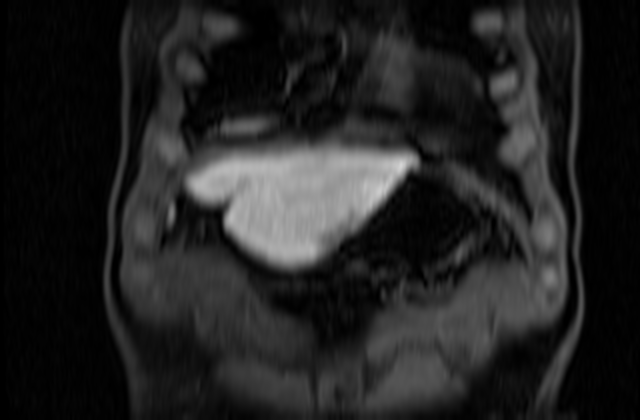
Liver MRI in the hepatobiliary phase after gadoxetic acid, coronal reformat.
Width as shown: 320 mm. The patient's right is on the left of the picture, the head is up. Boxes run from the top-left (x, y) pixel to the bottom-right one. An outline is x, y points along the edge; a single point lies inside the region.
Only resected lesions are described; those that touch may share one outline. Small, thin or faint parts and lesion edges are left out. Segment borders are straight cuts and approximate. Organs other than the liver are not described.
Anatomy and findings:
- S2: outline 323,140 362,140 365,147 412,147 413,153 290,153 291,147 320,147
- S3: outline 277,154 418,154 419,159 407,169 407,180 383,197 371,222 361,225 359,236 347,237 322,265 269,272 262,258 253,258 234,237 226,236 222,218 230,190 252,182
- S4: outline 233,154 274,154 275,159 252,181 245,181 242,188 231,188 227,202 197,202 192,194 194,176 200,175 203,168 210,168 213,161 230,161
No lesion that was later resected is cut by this slice.